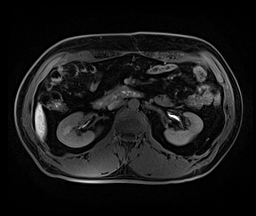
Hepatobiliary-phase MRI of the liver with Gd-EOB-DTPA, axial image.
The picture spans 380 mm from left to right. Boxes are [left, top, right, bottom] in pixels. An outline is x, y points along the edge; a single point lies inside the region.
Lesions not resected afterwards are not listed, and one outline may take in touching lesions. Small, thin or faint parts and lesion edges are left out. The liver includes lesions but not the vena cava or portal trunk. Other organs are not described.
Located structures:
- Liver: [35, 105, 45, 138]
- Right paraspinal muscle group (erector spinae): [64, 145, 125, 174]
- Left paraspinal muscle group (erector spinae): [130, 142, 189, 177]